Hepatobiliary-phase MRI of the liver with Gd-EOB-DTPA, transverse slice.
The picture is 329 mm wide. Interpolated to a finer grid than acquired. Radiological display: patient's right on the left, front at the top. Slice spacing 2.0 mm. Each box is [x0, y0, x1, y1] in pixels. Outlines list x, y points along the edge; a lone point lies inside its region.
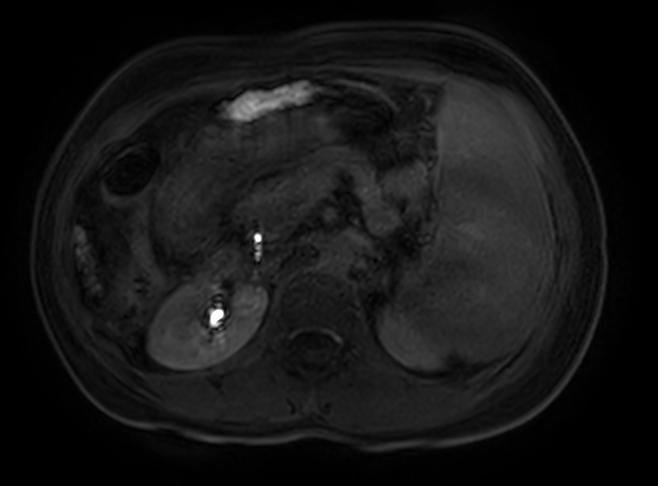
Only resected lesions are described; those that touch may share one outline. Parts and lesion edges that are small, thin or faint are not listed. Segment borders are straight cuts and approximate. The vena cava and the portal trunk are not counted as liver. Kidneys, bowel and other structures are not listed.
{"liver": "outline 300,82 317,86 327,93 316,93 307,103 282,107 264,113 255,119 222,119 226,108 244,92 267,92 269,94 272,90 277,90 282,86", "spleen": "outline 448,84 471,88 513,122 541,172 553,216 555,289 549,311 541,327 519,347 483,363 472,363 457,353 438,355 406,321 396,303 404,278 428,257 438,231 440,140 436,96"}